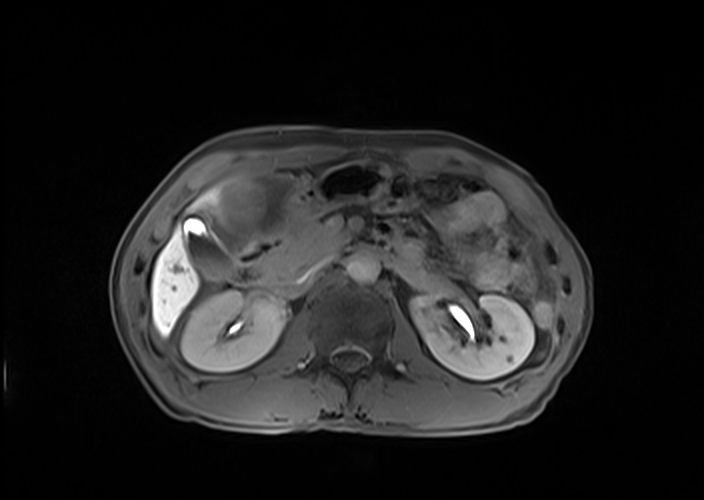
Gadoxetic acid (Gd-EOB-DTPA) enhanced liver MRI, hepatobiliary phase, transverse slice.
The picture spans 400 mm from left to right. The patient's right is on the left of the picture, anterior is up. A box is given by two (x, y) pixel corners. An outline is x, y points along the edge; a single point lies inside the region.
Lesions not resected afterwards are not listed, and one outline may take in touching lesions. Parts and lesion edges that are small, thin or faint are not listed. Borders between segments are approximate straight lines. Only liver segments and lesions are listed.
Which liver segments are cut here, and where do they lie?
Segment IV (left medial section) is seen at (248, 203). Segment V (right anterior section, inferior) lies at (173, 258). Segment VI (right posterior section, inferior) lies at (171, 292). The lesion is seen at (218, 180)-(267, 233), in segment IV, measuring 33 mm on this slice.